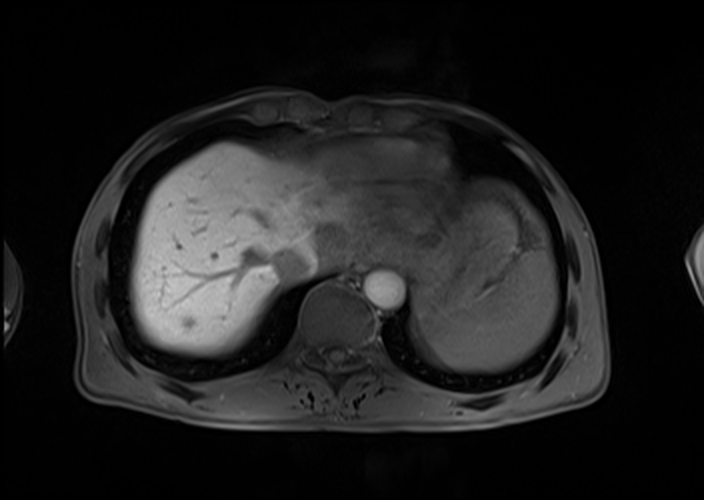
Hepatobiliary-phase MRI of the liver with Gd-EOB-DTPA, axial image.
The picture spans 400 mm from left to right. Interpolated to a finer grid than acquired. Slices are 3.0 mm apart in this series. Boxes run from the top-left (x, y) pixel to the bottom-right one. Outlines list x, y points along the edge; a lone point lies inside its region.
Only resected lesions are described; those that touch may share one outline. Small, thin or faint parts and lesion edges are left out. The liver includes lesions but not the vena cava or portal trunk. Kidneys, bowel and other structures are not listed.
{"liver": "(134, 144) to (415, 351)", "spleen": "(424, 256) to (549, 365)", "lesion": "(312, 196) to (411, 263); measuring 58 mm on this slice; hypointense to the surrounding liver"}